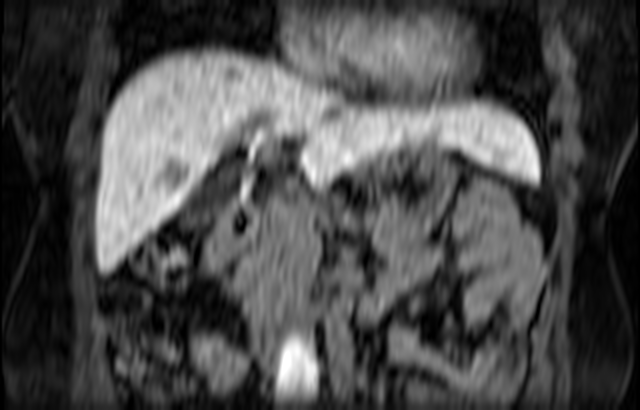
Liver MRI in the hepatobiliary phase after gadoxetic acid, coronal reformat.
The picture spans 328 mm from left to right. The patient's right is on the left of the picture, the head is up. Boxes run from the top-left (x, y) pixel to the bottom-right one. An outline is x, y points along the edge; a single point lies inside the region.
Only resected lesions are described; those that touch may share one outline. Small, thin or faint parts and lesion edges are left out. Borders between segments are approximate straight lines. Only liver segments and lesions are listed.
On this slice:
- S1: outline 323,171 336,171 335,182 330,184 328,190 311,190 310,178 320,178
- S2: outline 329,95 369,109 500,103 529,124 539,156 465,156 462,149 437,149 434,142 409,142 406,149 379,149 368,157 300,156 300,144 312,135 318,97
- S3: outline 295,157 366,157 367,162 359,163 356,170 343,170 340,177 336,170 323,170 320,177 299,177 300,165 294,162 and outline 477,157 540,157 543,182 519,183 516,177 503,177 500,170 481,170
- S4: outline 262,62 279,63 271,69 273,75 304,75 307,82 324,82 329,90 328,95 317,97 311,135 304,142 291,142 288,149 258,149 262,124 268,114 268,69
- S5: outline 100,157 218,157 219,162 213,165 204,183 197,183 194,190 185,192 182,211 177,211 174,218 165,218 161,230 155,231 152,238 141,238 110,272 99,272 94,220 98,210
- S8: outline 173,48 234,48 237,55 254,55 267,69 267,114 257,138 257,149 229,149 226,156 220,157 100,156 102,124 118,90 137,68 144,68 155,55 170,55
This slice passes through no resected lesion.